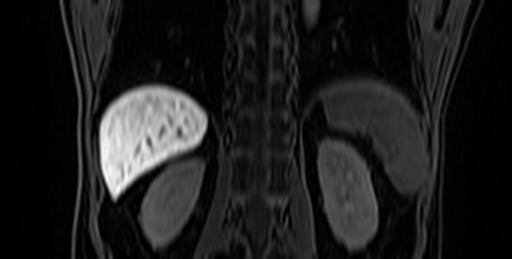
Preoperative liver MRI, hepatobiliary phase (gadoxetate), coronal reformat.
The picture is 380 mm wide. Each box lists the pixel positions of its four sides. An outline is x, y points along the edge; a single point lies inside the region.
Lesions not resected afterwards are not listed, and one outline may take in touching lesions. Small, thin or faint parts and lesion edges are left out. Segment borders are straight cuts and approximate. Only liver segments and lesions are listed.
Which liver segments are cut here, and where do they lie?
Segment VI lies at (127, 148). Segment VII lies at (152, 103).
No lesion that was later resected is cut by this slice.